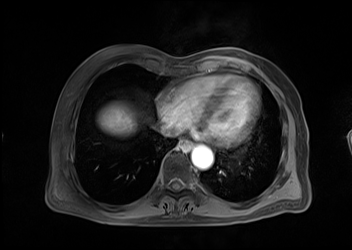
Hepatobiliary-phase MRI of the liver with Gd-EOB-DTPA: 6 axial slices through the liver, ordered from head to feet.
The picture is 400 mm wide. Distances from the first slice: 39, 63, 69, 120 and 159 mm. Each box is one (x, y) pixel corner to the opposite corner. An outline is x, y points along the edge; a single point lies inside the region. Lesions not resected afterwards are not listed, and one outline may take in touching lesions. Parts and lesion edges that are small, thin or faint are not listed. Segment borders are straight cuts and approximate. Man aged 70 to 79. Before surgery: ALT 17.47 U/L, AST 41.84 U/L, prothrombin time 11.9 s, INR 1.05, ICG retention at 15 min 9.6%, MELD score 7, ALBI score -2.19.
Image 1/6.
Seen here: segment VIII.
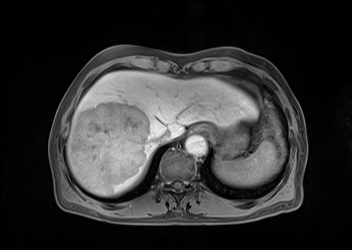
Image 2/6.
Seen here: segments I, II, IV, VII and VIII. Lesion at (67, 101) to (149, 196), located in segment VIII, extending into segment VII, measuring 112 mm on this slice.
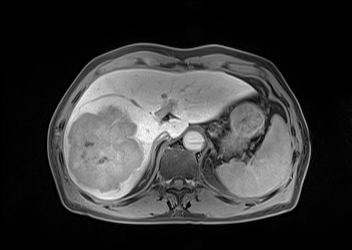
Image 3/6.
Seen here: segments I, II, IV, VII and VIII. Lesion at (66, 107) to (143, 193), located in segments VII and VIII, 101 mm across on this slice.
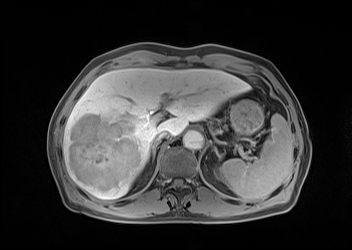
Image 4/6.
Seen here: segments I, III, IV, VII and VIII. Lesion at (68, 114) to (141, 191), lying in segments VII and VIII, measuring 92 mm on this slice.
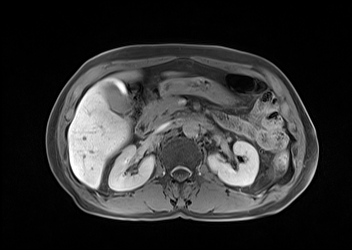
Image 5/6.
Seen here: segments V and VI.
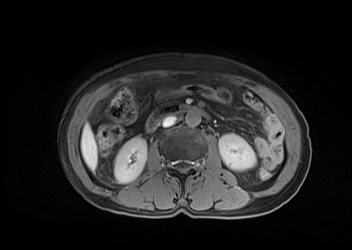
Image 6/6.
Seen here: the liver.
Summary: lesion in segments VII and VIII, up to 113 mm across; later resected. Histology of the resected specimen: hepatocellular carcinoma.
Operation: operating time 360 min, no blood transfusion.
Outcome: no grade B/C post-hepatectomy liver failure.